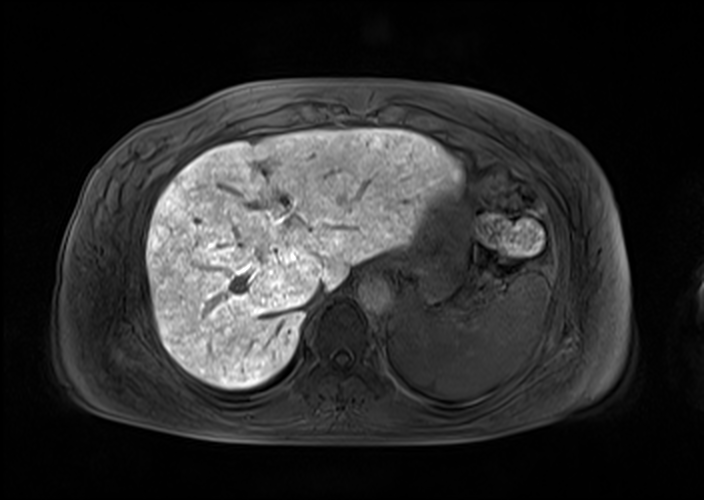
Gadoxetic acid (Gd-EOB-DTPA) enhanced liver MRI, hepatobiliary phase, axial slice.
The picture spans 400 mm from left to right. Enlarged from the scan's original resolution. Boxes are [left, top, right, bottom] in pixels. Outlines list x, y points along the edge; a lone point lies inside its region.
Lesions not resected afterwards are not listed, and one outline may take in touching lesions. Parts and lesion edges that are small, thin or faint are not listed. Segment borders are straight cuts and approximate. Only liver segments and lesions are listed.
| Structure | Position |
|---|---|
| segment I | outline 326,256 339,258 349,264 349,273 345,281 338,285 335,291 326,291 324,284 320,281 322,264 326,261 |
| segment II | outline 348,128 413,130 439,142 465,170 465,183 459,197 444,191 423,214 411,238 413,241 353,265 326,255 288,133 292,130 |
| segment IV | outline 280,134 289,134 321,236 325,250 321,275 296,267 158,199 164,186 202,152 234,142 255,146 266,136 |
| segment VII | outline 292,310 303,310 305,319 299,326 291,359 279,373 251,387 226,389 200,381 172,357 164,343 164,338 |
| segment VIII | outline 156,200 315,274 321,282 319,291 299,309 160,339 152,319 146,277 146,234 |
This slice passes through no resected lesion.